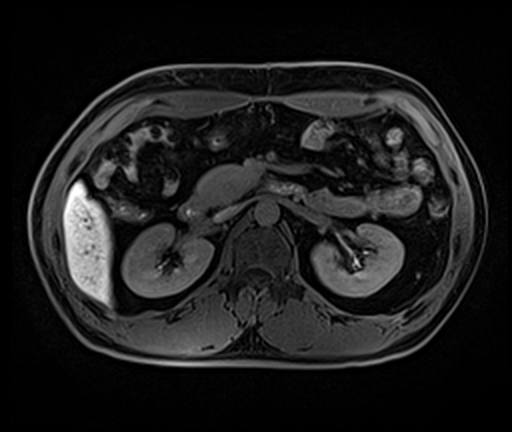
Gd-EOB-DTPA MRI, hepatobiliary phase, before liver resection, axial image.
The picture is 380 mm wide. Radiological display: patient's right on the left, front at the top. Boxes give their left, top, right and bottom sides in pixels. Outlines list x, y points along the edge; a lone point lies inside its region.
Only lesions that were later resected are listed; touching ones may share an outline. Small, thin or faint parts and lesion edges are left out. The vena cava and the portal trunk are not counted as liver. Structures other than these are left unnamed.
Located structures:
- Liver: outline (74, 184) (83, 186) (85, 199) (93, 202) (99, 208) (107, 228) (107, 241) (109, 242) (109, 271) (107, 272) (109, 276) (109, 301) (107, 303) (86, 293) (74, 281) (70, 273) (68, 252) (66, 251) (66, 232) (64, 231) (64, 210)
- Right paraspinal musculature: outline (212, 290) (225, 294) (226, 310) (228, 302) (246, 296) (253, 300) (247, 321) (231, 310) (239, 333) (225, 341) (176, 351) (150, 347) (124, 333) (126, 324) (138, 320) (173, 324) (190, 306) (196, 309) (196, 298)
- Left paraspinal musculature: outline (262, 300) (275, 300) (278, 308) (290, 300) (309, 300) (318, 318) (324, 317) (318, 309) (323, 308) (330, 328) (346, 322) (375, 324) (383, 337) (355, 351) (310, 353) (313, 343) (286, 351) (262, 329)